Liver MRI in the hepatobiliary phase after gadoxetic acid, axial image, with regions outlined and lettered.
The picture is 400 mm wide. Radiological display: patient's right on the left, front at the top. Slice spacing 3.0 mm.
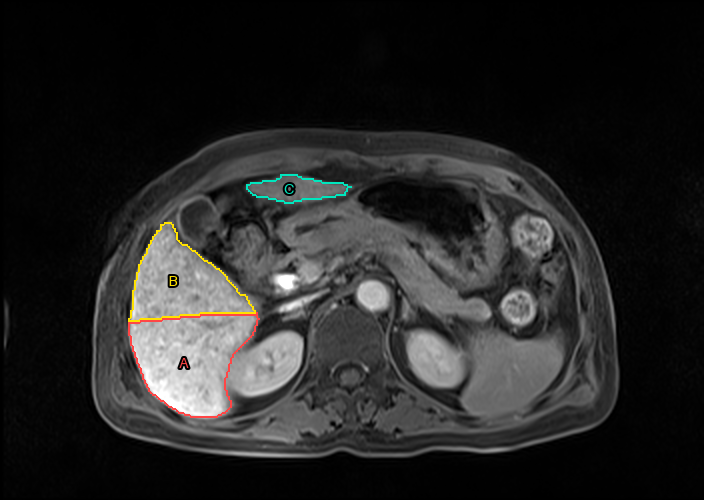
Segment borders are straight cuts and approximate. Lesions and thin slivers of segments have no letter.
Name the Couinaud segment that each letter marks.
A: segment 6
B: segment 5
C: segment 3